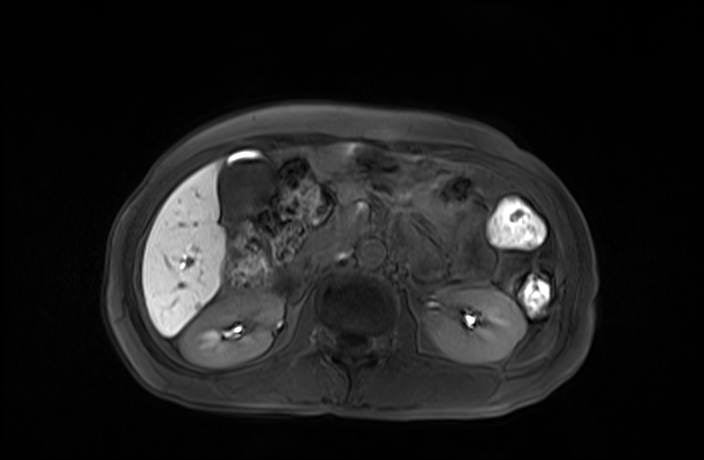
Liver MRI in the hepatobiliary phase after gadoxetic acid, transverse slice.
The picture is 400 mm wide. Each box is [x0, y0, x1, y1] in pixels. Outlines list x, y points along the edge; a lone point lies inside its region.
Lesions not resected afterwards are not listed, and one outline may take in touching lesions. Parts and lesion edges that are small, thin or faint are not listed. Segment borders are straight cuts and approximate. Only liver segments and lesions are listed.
Couinaud segment V lies at (185, 235). Couinaud segment VI is seen at (174, 297). The lesion lies at [184, 244, 203, 257], lying in Couinaud segment V, longest diameter 12 mm here.